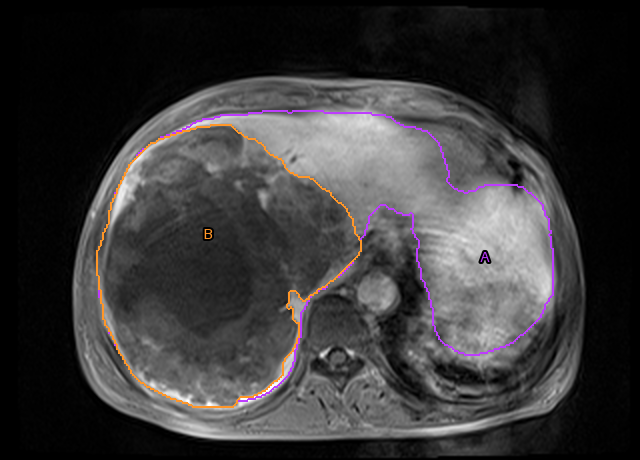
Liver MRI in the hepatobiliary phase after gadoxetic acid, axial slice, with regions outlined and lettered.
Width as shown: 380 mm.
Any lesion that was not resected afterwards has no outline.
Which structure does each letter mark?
A: liver
B: focal liver lesion (later resected)